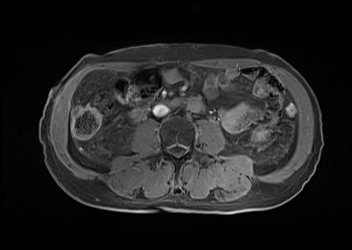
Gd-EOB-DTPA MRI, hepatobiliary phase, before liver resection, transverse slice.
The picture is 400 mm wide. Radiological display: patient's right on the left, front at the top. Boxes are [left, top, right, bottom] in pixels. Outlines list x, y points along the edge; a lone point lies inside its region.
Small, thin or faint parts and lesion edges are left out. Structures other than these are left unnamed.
The right paraspinal muscle group (erector spinae) occupies outline 140,165 148,165 147,171 153,176 157,175 158,168 167,167 170,174 166,185 168,188 167,191 159,196 147,197 141,189 128,194 118,191 111,184 112,180 117,176 131,171. The left paraspinal muscle group (erector spinae) lies at outline 217,165 244,177 248,182 247,189 228,200 217,198 216,195 223,191 218,188 210,191 204,198 192,197 187,193 188,183 184,181 186,167 197,168 200,173.